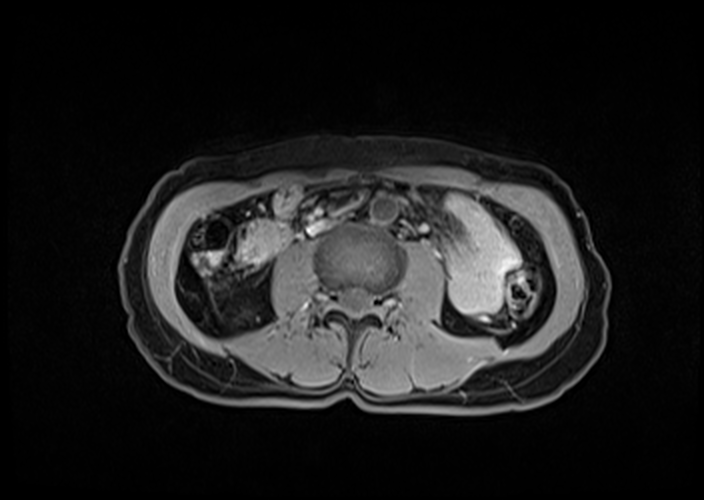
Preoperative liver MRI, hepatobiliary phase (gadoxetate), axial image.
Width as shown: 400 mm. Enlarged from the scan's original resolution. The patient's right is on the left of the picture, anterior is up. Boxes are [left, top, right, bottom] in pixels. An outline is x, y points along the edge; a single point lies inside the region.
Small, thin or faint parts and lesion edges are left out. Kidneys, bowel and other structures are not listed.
The right paraspinal muscle group is seen at outline 320,334 335,334 343,340 343,355 335,364 339,372 335,383 304,385 291,375 282,377 260,371 250,361 254,348 296,338 305,338 309,342 312,336. The left paraspinal muscle group lies at outline 378,336 398,346 437,350 438,354 471,362 473,369 439,389 418,385 409,395 380,395 364,389 358,379 366,371 362,346.